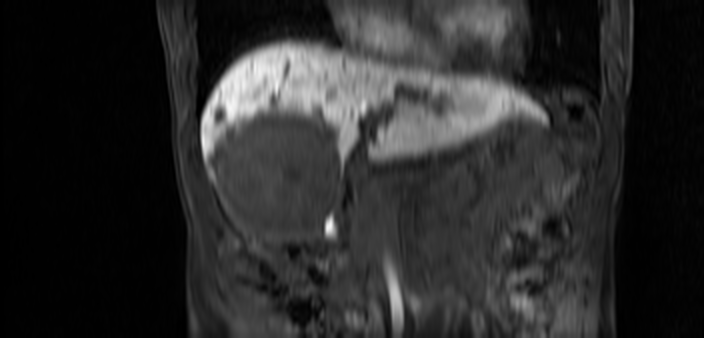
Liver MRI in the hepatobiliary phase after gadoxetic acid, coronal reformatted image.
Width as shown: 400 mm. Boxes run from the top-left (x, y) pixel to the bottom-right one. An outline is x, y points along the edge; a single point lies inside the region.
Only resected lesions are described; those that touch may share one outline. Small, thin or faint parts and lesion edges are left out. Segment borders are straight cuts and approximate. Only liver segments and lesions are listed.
S2: (431, 99). S3 lies at (402, 142). S4 lies at (346, 88). S5 is seen at (265, 176). S8 is seen at (276, 86). The liver lesion occupies (206, 111) to (343, 237), lying in S5, partly also S4, longest diameter 82 mm here, hypointense relative to the liver.